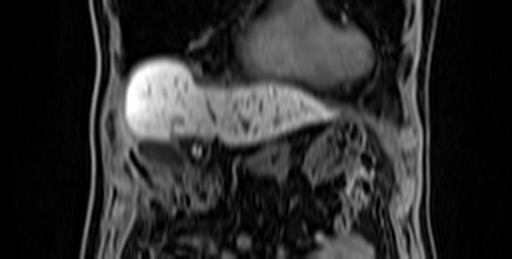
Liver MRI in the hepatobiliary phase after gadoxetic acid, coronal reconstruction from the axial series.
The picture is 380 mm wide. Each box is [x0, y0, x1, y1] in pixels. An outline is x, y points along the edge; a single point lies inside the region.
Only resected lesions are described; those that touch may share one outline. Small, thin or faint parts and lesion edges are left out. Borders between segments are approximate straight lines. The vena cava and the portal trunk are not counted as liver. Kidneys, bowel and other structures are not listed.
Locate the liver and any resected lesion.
The liver occupies outline 154,57 191,69 201,89 238,89 250,85 255,77 272,77 294,81 305,93 334,105 339,112 329,120 291,128 278,141 260,141 258,145 225,145 221,137 207,141 195,133 137,137 132,126 124,124 130,116 128,102 119,100 118,94 132,83 126,79 130,69.
This slice passes through no resected lesion.